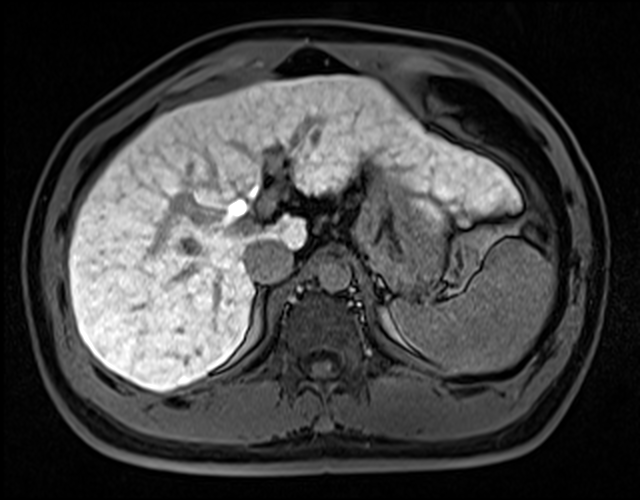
Hepatobiliary-phase MRI of the liver with Gd-EOB-DTPA, axial slice.
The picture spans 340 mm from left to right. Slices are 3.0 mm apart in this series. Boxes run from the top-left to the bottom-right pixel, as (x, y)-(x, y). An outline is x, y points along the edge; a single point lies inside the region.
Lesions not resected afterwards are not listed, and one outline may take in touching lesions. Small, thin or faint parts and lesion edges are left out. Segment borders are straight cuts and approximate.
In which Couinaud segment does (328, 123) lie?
S3.
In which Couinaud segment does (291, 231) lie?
S1.
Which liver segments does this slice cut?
S1, S3, S4, S7 and S8.
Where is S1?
(254, 214)-(307, 249).